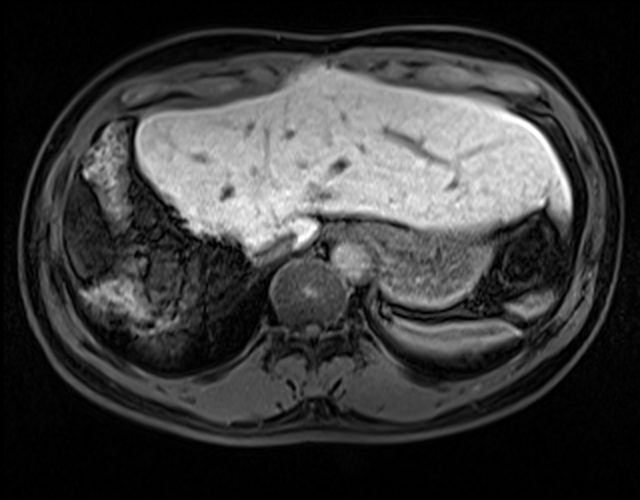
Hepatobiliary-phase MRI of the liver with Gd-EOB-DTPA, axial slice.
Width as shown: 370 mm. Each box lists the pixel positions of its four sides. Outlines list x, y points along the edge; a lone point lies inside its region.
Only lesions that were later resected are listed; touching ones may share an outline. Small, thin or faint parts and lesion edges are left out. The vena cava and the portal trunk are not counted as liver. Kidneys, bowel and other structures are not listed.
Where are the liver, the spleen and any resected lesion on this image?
The liver occupies left=136, top=66, right=569, bottom=247. Spleen: outline (398, 322) (422, 332) (480, 326) (507, 326) (509, 329) (493, 337) (442, 343) (414, 339) (396, 325).